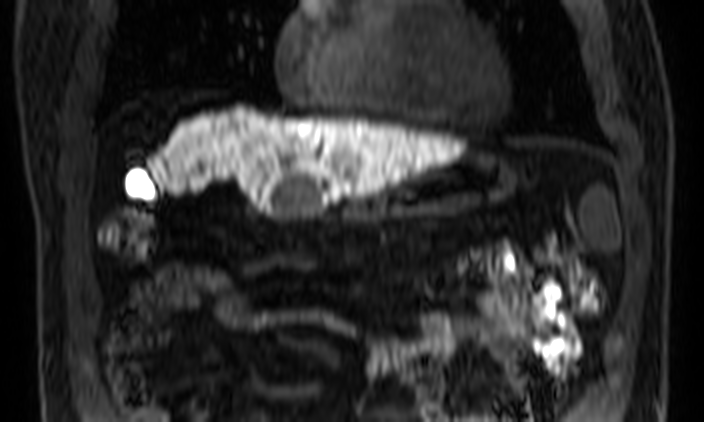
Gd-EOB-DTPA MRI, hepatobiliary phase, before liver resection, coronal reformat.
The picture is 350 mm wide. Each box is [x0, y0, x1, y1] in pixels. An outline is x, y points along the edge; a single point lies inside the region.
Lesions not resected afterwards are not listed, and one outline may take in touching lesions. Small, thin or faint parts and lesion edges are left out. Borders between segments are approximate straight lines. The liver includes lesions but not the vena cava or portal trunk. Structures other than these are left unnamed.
{"liver": "outline 218,113 253,113 265,121 308,117 389,121 463,139 459,155 446,164 408,172 388,188 366,196 339,196 310,216 271,216 250,199 236,176 211,180 194,192 175,192 156,183 148,167 154,161 146,157 158,157 178,125", "spleen": "outline 587,189 606,189 611,194 617,214 617,248 592,248 586,239 580,227 580,202", "lesion": "outline 284,173 307,173 315,178 323,199 313,206 310,216 277,216 270,207 278,178; lying in segment III; 27 mm across on this slice; darker than the surrounding parenchyma"}